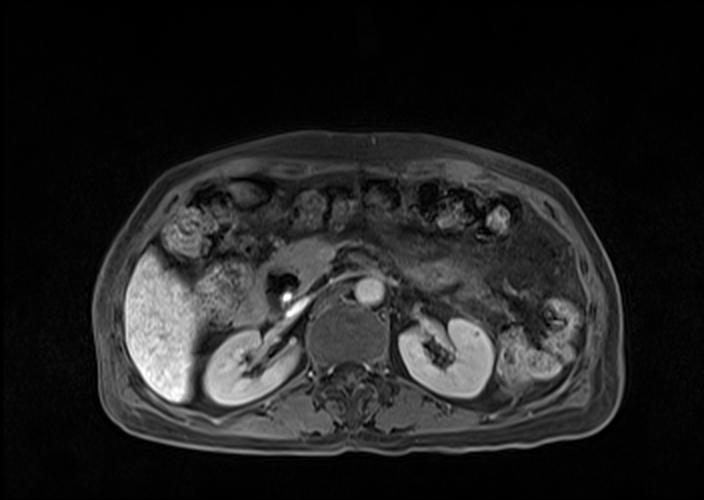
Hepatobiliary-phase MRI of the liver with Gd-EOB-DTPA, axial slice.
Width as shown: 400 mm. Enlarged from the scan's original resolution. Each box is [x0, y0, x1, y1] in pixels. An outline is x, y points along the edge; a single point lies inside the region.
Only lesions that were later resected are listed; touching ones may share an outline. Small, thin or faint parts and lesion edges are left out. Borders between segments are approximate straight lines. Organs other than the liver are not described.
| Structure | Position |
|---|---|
| segment V (right anterior section, inferior) | outline 146,250 153,252 168,270 181,278 195,314 193,319 141,329 124,327 126,284 132,268 |
| segment VI (right posterior section, inferior) | outline 188,320 193,320 189,389 185,401 172,403 156,393 138,373 126,347 126,330 169,326 |